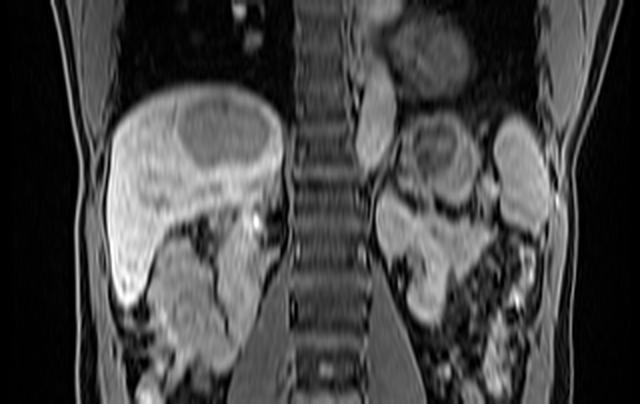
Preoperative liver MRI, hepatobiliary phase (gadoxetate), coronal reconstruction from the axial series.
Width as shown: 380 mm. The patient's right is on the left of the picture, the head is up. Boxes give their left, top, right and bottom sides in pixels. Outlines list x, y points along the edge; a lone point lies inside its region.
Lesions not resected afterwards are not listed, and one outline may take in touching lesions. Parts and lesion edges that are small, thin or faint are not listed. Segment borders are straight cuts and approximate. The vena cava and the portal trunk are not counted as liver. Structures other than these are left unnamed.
On this slice:
- Liver: outline (175, 86) (232, 86) (276, 111) (283, 142) (281, 165) (263, 178) (261, 195) (253, 198) (252, 206) (199, 211) (192, 221) (171, 226) (149, 263) (145, 291) (134, 307) (121, 307) (112, 281) (106, 230) (112, 132) (135, 106)
- Spleen: outline (509, 111) (519, 117) (521, 126) (533, 132) (537, 147) (535, 155) (543, 167) (547, 195) (543, 198) (545, 205) (541, 208) (539, 220) (532, 226) (528, 221) (517, 221) (511, 216) (502, 200) (498, 137)
- Hepatic lesion: outline (201, 91) (228, 91) (237, 101) (256, 101) (267, 117) (271, 127) (267, 145) (248, 166) (220, 166) (219, 170) (216, 166) (212, 176) (203, 176) (202, 167) (188, 155) (182, 145) (178, 122) (188, 109) (186, 102) (194, 101); in segment 7; measuring 56 mm on this slice; darker than the surrounding parenchyma